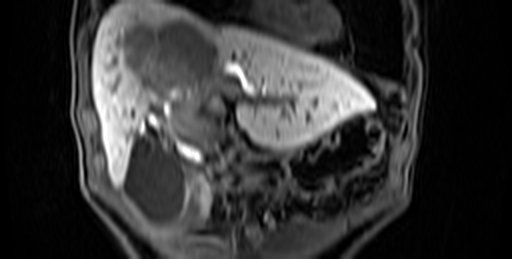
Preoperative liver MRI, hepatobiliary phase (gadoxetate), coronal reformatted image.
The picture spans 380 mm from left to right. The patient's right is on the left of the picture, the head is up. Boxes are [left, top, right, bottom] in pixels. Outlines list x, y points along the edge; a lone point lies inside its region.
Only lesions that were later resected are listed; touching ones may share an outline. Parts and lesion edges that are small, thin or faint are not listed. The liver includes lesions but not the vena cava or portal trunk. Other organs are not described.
{"liver": "box [92, 0, 377, 185]", "hepatic lesion": "outline 169,16 192,20 219,53 217,75 201,86 211,91 195,114 198,125 209,126 204,137 177,137 168,128 164,118 179,117 178,110 156,104 116,43 128,39 123,28 153,28; 101 mm across on this slice; hypointense to the surrounding liver"}